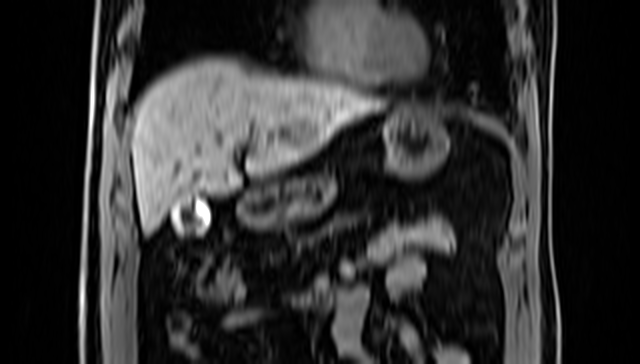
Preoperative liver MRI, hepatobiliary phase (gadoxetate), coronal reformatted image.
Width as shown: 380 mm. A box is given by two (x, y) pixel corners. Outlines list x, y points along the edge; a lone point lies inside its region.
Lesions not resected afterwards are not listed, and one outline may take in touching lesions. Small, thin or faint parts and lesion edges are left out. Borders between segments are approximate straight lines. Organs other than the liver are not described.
Couinaud segment II is seen at outline (284, 81) (334, 81) (337, 86) (350, 86) (365, 96) (378, 96) (383, 104) (380, 110) (369, 110) (366, 115) (357, 115) (354, 120) (349, 120) (347, 125) (339, 125) (322, 146) (256, 146) (274, 119). Couinaud segment III: outline (256, 147) (319, 147) (319, 150) (305, 156) (302, 161) (283, 166) (280, 171) (271, 171) (268, 176) (251, 176) (246, 163). Couinaud segment IV lies at outline (204, 56) (236, 61) (243, 71) (276, 76) (283, 84) (261, 140) (235, 147) (233, 165) (241, 178) (235, 190) (215, 195) (191, 191) (164, 211) (150, 160) (158, 81). Couinaud segment V: outline (149, 161) (161, 193) (163, 216) (157, 226) (153, 226) (150, 232) (145, 232) (138, 205) (134, 162). Couinaud segment VIII is seen at outline (155, 81) (157, 81) (157, 109) (153, 122) (155, 130) (151, 132) (153, 137) (153, 155) (148, 161) (134, 161) (132, 137) (136, 125) (136, 112) (142, 97). The liver lesion occupies outline (285, 116) (310, 116) (313, 121) (321, 122) (321, 135) (312, 151) (293, 151) (291, 146) (278, 145) (280, 132) (276, 127), in Couinaud segment II, 29 mm across on this slice, hypointense to the surrounding liver.